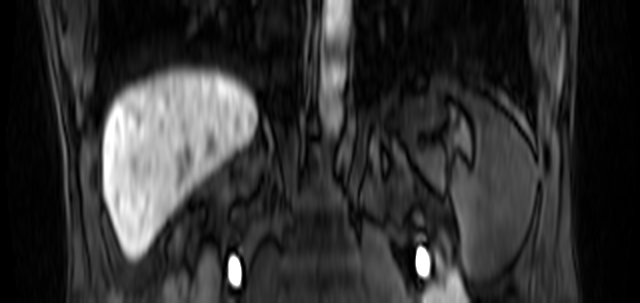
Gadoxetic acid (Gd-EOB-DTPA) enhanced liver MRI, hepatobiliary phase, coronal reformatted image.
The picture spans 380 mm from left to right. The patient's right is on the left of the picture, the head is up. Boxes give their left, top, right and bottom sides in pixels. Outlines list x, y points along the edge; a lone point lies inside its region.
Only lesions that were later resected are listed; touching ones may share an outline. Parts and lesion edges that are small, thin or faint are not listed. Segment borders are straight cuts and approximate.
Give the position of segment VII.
Outline (163, 71) (218, 71) (221, 76) (230, 76) (249, 92) (255, 107) (255, 120) (110, 120) (116, 97) (127, 86) (146, 81) (149, 76) (160, 76).
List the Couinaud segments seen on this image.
Segments VI and VII.
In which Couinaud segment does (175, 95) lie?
Segment VII.
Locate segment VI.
Outline (109, 121) (255, 121) (255, 124) (245, 145) (233, 150) (214, 171) (209, 171) (197, 181) (167, 213) (141, 256) (127, 257) (104, 195) (102, 147).